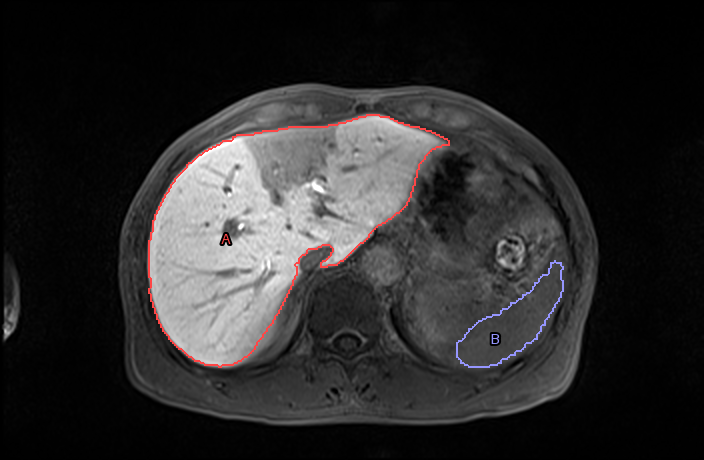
Liver MRI in the hepatobiliary phase after gadoxetic acid, transverse slice, with regions outlined and lettered.
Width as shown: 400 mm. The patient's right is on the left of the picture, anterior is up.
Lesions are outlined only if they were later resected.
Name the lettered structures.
A: liver
B: spleen